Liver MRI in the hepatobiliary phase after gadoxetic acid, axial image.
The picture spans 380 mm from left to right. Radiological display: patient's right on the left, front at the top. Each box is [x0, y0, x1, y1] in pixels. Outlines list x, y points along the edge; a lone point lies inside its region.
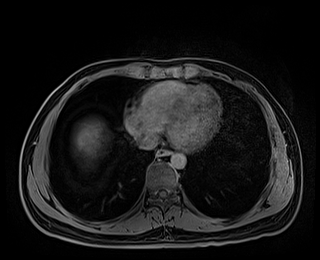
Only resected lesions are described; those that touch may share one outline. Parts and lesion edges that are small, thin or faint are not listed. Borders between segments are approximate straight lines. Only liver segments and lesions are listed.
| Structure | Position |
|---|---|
| Couinaud segment VIII | (90, 141) |